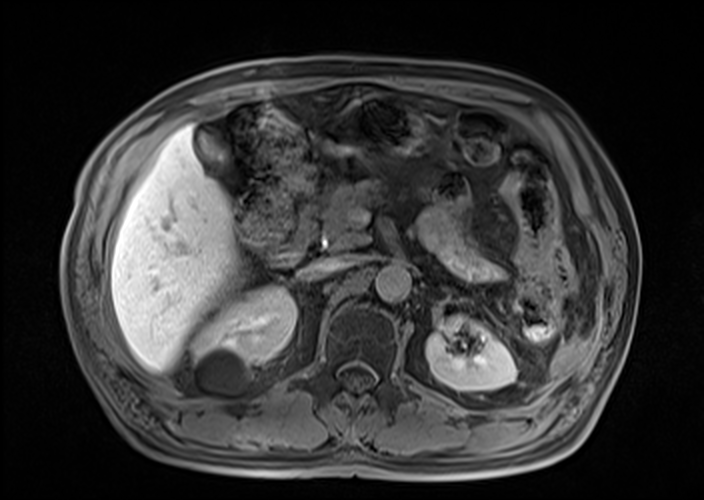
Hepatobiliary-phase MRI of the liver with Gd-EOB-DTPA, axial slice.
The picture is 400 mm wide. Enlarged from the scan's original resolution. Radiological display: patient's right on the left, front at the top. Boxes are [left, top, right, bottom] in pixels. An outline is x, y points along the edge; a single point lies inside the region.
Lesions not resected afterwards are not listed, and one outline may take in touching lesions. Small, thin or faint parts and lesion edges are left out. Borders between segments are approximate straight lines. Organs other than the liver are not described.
S5: [112, 128, 231, 281]. S6 lies at [112, 282, 219, 373].
This slice passes through no resected lesion.